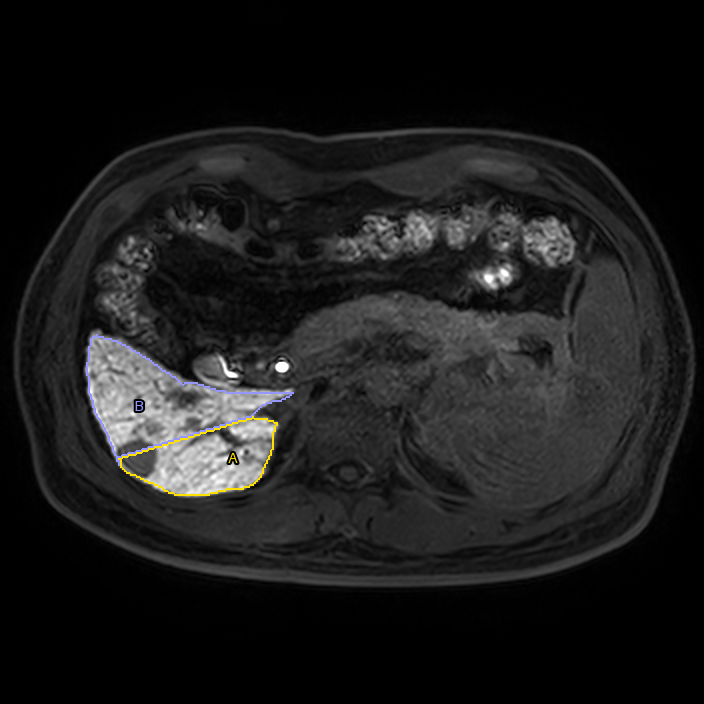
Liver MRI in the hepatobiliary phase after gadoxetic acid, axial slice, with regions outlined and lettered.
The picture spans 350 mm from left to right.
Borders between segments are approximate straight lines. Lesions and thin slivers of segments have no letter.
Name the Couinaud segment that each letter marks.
A: Couinaud segment VI
B: Couinaud segment V